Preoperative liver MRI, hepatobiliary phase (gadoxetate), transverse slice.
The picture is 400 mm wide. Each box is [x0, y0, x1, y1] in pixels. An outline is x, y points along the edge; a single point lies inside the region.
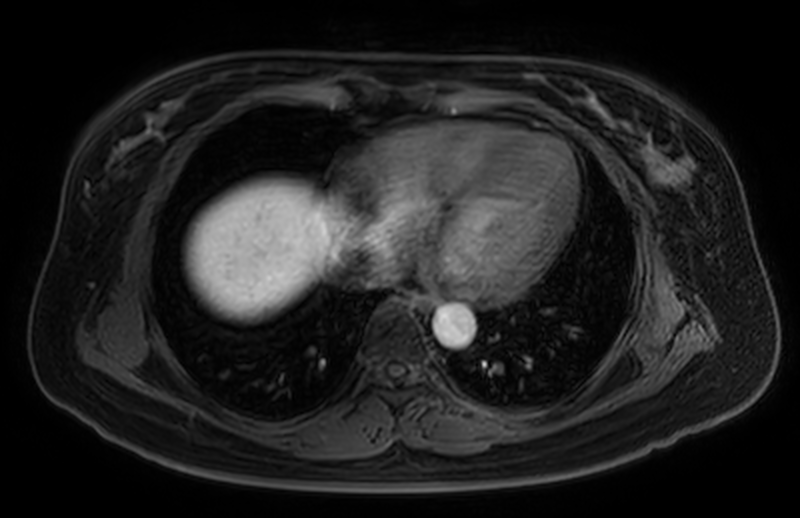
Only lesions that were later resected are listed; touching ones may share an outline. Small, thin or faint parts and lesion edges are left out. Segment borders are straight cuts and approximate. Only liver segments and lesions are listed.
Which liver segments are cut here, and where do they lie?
Segment 4: outline 270,180 307,188 333,212 337,237 329,251 322,253 222,201 240,188. Segment 8 occupies outline 218,202 321,252 323,263 319,271 283,303 231,311 214,307 192,279 190,238 198,220.